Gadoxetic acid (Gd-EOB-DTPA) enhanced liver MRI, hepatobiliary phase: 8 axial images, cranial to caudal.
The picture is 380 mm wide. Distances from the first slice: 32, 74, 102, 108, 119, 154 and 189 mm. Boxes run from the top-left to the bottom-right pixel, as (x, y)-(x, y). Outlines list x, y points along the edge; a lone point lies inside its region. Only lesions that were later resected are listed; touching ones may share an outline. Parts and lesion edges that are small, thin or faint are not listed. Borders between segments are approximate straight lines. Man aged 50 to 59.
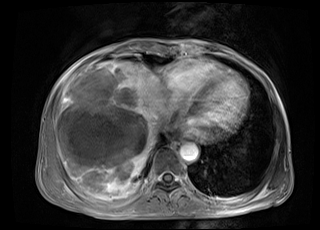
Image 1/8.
Cuts segments VII and VIII. Hepatic lesion at (55, 61)-(169, 197), lying in segments VII and VIII, 167 mm across on this slice.
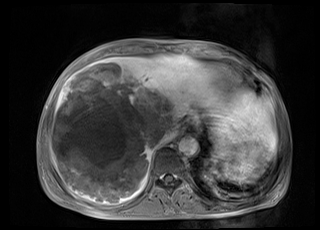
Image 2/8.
Cuts the liver. Hepatic lesion at (48, 62)-(180, 203), 170 mm across on this slice, hypointense relative to the liver.
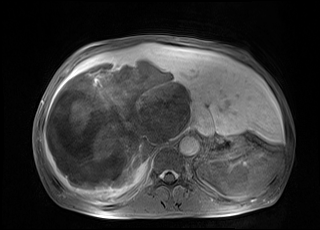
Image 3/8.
Cuts the liver. Hepatic lesion at (45, 59)-(191, 194), 185 mm across on this slice, hypointense relative to the liver.
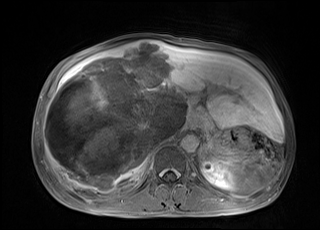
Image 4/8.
Cuts the liver. Hepatic lesion at (44, 41)-(188, 191), longest diameter 192 mm here, hypointense to the surrounding liver.
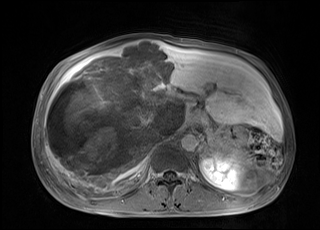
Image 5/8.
Cuts the liver. Hepatic lesion at (44, 40)-(185, 189), 188 mm across on this slice, darker than the surrounding parenchyma.
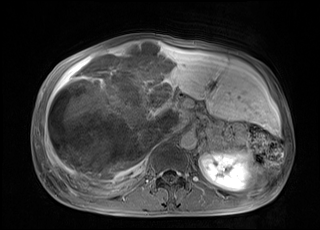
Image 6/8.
Cuts the liver. Hepatic lesion at (47, 41)-(197, 181), longest diameter 183 mm here, darker than the surrounding parenchyma.
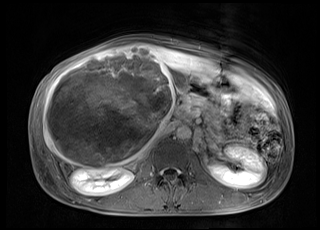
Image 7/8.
Cuts the liver. Hepatic lesion at (46, 47)-(172, 167), measuring 164 mm on this slice, hypointense relative to the liver.
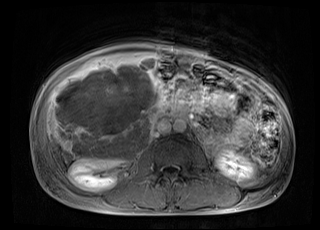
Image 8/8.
Cuts segments V and VI. Hepatic lesion at (55, 57)-(157, 160), located in segments V and VI, measuring 152 mm on this slice, hypointense relative to the liver.
Impression: hepatic lesion, up to 192 mm across; later resected. Pathology after resection: hepatic metastasis.